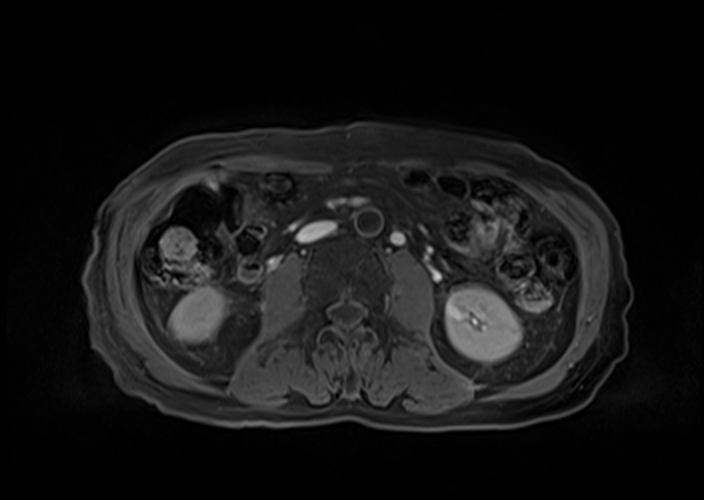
Liver MRI in the hepatobiliary phase after gadoxetic acid, axial slice.
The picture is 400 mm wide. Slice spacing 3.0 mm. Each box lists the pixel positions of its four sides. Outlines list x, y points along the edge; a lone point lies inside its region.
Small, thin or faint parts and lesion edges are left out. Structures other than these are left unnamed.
{"right paraspinal musculature": "left=232, top=348, right=341, bottom=405", "left paraspinal musculature": "left=368, top=350, right=475, bottom=413"}